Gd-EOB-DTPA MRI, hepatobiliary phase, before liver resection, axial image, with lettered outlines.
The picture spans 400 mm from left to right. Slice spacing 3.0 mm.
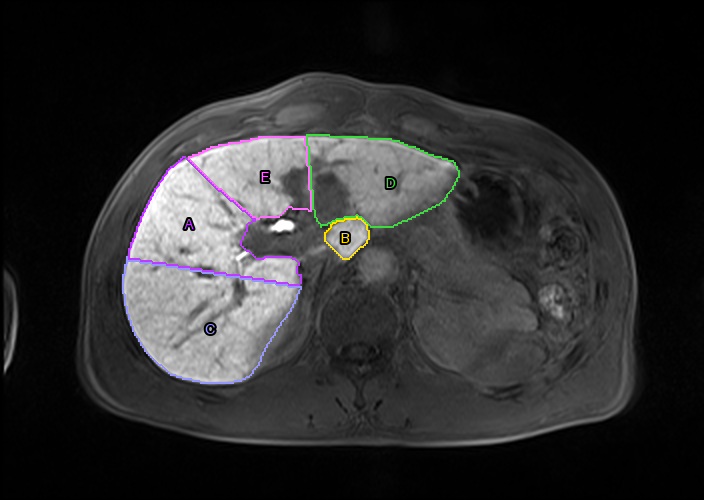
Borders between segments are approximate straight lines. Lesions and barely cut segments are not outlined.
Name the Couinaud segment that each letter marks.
A: Couinaud segment VIII
B: Couinaud segment I
C: Couinaud segment VII
D: Couinaud segment III
E: Couinaud segment IV